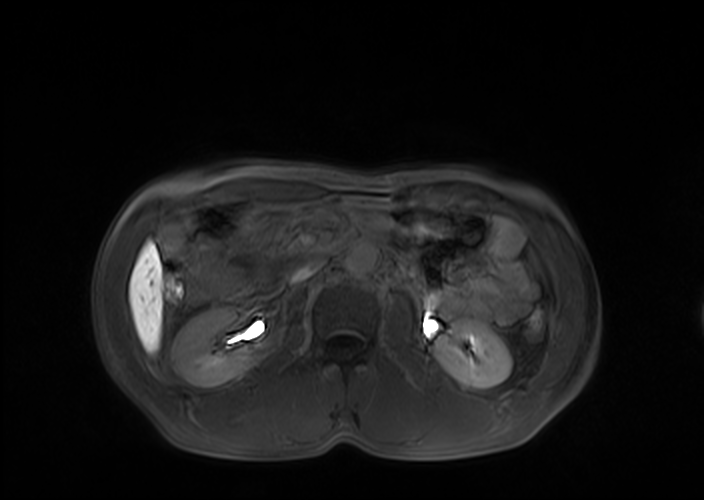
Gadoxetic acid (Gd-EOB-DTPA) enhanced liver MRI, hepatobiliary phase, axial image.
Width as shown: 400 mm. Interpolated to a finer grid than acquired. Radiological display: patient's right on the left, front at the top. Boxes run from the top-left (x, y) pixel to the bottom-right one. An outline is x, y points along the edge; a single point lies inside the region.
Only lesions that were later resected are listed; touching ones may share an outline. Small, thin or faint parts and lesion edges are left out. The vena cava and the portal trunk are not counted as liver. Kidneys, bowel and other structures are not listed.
The liver lies at outline 146,242 155,246 161,268 161,321 157,347 153,351 144,349 130,307 130,278. The right paraspinal muscle group occupies outline 304,362 314,372 325,374 328,368 339,372 339,403 331,412 331,425 327,431 301,443 236,445 204,425 198,408 208,396 259,384. The left paraspinal muscle group lies at outline 382,362 397,362 418,376 433,378 450,392 475,394 491,412 489,425 477,439 463,443 422,445 419,441 400,443 374,437 360,427 350,401 350,386 354,374 373,372.